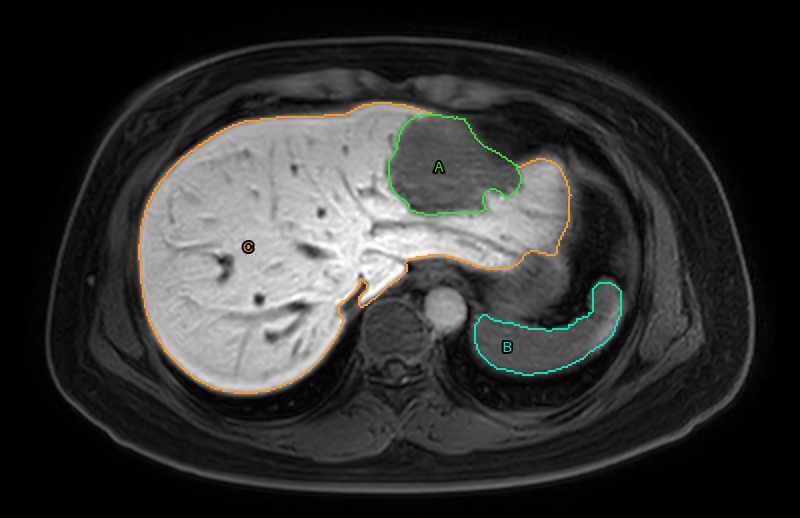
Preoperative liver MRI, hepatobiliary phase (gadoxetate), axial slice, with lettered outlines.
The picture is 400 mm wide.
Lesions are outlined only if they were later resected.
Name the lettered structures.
A: hepatic lesion (later resected)
B: spleen
C: liver